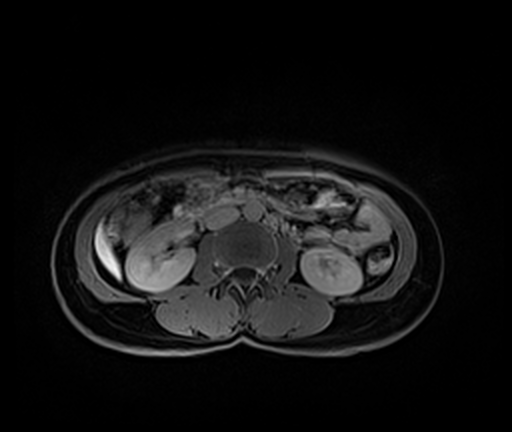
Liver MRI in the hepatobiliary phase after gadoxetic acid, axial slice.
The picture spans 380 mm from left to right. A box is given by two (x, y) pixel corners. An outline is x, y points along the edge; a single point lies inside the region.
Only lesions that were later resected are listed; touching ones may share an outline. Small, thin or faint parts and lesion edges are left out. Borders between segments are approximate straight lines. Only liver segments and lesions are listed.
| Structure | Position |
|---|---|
| segment VI | outline (106, 246) (109, 248) (109, 251) (117, 264) (119, 277) (114, 275) (104, 265) (104, 262) (98, 255) (98, 250) (96, 248) (105, 248) |